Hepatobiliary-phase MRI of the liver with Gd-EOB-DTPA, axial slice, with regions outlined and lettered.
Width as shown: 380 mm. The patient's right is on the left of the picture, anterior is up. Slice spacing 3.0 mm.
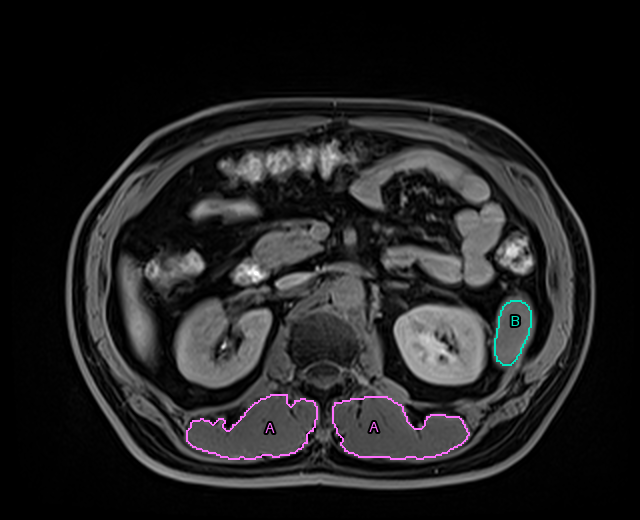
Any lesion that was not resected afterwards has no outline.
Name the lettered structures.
A: back muscle group (paraspinal)
B: spleen